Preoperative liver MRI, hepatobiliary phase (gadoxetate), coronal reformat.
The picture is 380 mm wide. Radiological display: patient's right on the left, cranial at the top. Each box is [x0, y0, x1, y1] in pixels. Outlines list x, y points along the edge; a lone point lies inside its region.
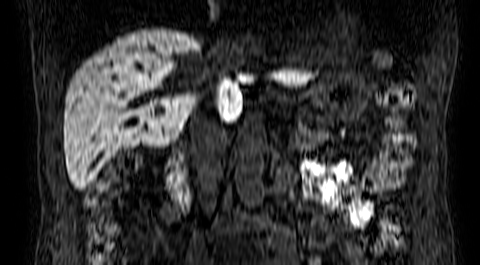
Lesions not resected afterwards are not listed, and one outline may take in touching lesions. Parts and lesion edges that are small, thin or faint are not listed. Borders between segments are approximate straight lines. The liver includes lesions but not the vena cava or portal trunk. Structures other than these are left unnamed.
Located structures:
- Liver: outline 153,28 191,35 195,43 204,45 207,55 203,57 218,68 212,71 218,75 208,77 209,85 199,85 200,90 177,93 194,97 188,98 191,108 178,133 167,143 149,145 139,140 122,145 90,181 78,188 68,171 64,148 70,83 104,45 and outline 223,78 229,78 230,81 238,83 242,98 241,113 231,123 220,118 214,97 218,83 and outline 280,68 299,68 300,71 309,71 311,77 300,85 286,85 285,82 275,80 273,77 273,73
- Focal liver lesion: outline 189,50 195,50 193,56 208,61 218,70 212,71 215,75 199,75 197,80 203,82 193,82 190,87 174,87 179,85 173,72 176,63 184,61; in segment VIII; measuring 39 mm on this slice; hypointense relative to the liver